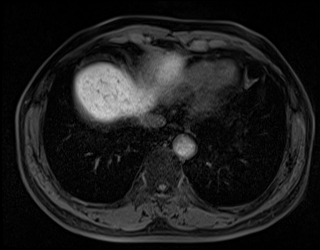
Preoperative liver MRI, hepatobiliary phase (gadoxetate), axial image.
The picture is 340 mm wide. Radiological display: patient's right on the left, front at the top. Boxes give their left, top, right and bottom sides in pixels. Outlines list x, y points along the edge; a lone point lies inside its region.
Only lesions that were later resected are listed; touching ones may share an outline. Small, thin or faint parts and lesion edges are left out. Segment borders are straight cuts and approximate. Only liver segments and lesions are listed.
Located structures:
- Segment II: outline (165, 55) (181, 56) (182, 66) (177, 76) (165, 87) (158, 91) (157, 59)
- Segment IV: outline (154, 60) (156, 60) (157, 66) (158, 93) (152, 106) (137, 112) (131, 110) (90, 75) (85, 68) (95, 63) (108, 64) (122, 72) (138, 89) (140, 78) (147, 64)
- Segment VIII: outline (82, 69) (85, 69) (90, 76) (132, 111) (112, 119) (95, 119) (87, 114) (79, 103) (74, 89) (74, 80) (78, 72)
No lesion that was later resected is cut by this slice.